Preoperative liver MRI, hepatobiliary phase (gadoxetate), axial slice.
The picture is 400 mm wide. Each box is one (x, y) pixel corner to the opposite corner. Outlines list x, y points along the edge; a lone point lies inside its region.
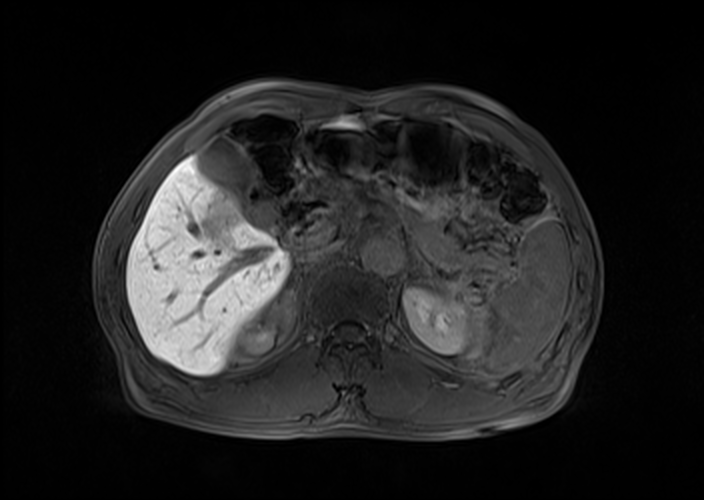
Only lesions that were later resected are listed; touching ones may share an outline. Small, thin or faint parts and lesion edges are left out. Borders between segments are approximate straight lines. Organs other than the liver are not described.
S5 lies at (190, 218). S6: (187, 314).